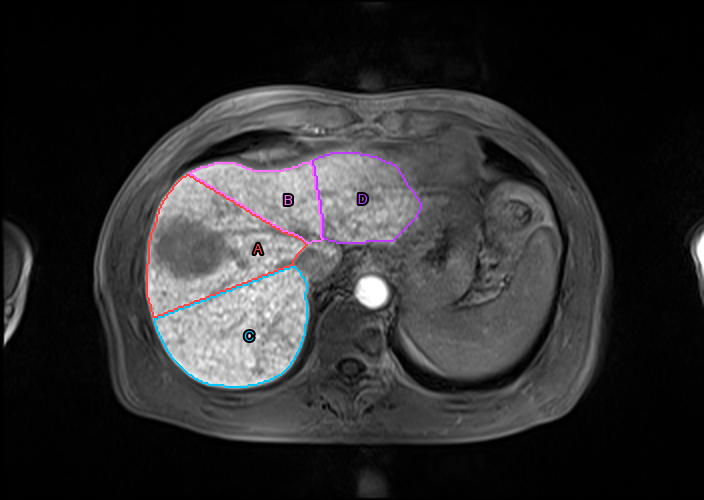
Hepatobiliary-phase MRI of the liver with Gd-EOB-DTPA, transverse slice, with regions outlined and lettered.
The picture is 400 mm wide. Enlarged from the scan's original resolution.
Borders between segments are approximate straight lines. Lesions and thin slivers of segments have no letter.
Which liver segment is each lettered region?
A: segment VIII (right anterior section, superior)
B: segment IV (left medial section)
C: segment VII (right posterior section, superior)
D: segment II (left lateral section, superior)